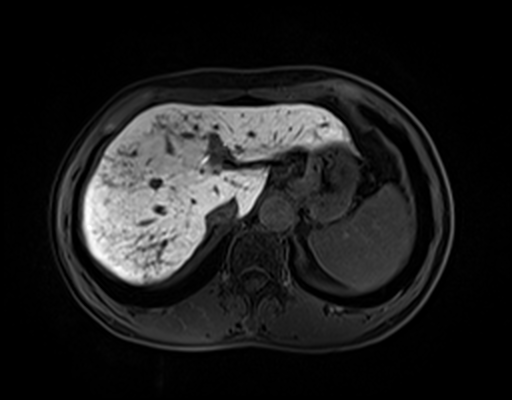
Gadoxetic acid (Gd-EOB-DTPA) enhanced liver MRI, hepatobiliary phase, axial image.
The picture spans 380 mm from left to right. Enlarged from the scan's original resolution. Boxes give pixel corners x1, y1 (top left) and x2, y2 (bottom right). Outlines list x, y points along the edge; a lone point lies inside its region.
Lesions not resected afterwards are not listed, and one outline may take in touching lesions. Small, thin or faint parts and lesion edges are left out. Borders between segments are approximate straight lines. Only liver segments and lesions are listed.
{"segment I (caudate lobe)": "x1=218 y1=168 x2=267 y2=215", "segment II (left lateral section, superior)": "x1=218 y1=104 x2=345 y2=161", "segment IV (left medial section)": "outline 164,104 217,106 217,123 221,137 217,133 212,133 205,150 207,163 214,172 221,172 217,187 178,157 161,139 130,123 142,112", "segment VII (right posterior section, superior)": "x1=84 y1=208 x2=207 y2=283", "segment VIII (right anterior section, superior)": "outline 128,124 133,124 161,140 192,170 215,186 219,205 209,211 84,207 88,184 96,173 106,148"}
No lesion that was later resected is cut by this slice.